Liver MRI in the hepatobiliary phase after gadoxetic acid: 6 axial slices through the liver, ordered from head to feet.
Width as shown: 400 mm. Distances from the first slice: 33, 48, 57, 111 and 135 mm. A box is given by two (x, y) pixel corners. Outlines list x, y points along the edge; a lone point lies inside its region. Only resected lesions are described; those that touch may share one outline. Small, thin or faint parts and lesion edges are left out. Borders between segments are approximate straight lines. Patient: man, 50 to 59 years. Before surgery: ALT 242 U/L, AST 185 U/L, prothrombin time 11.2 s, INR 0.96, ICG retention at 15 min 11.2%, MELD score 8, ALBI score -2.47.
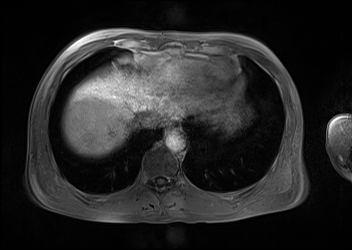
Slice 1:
Shows segments 4, 7 and 8. Liver lesion at (61, 97)-(122, 152), lying in segment 7, 70 mm across on this slice, darker than the surrounding parenchyma.
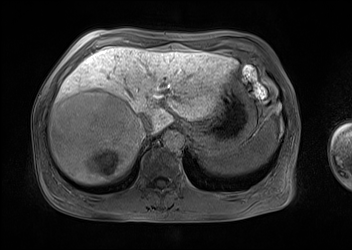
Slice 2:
Shows segments 1, 2, 4, 7 and 8. Liver lesion at (49, 90)-(139, 183), lying in segment 7, longest diameter 112 mm here, hypointense relative to the liver.
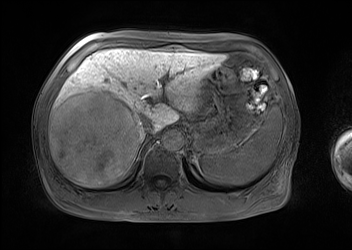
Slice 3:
Shows segments 1, 3, 4, 7 and 8. Liver lesion at (51, 94)-(138, 183), lying in segment 7, longest diameter 105 mm here, hypointense relative to the liver.
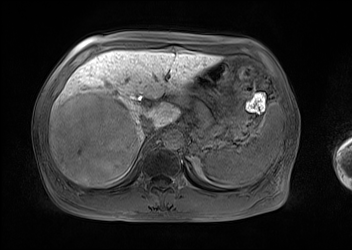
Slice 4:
Shows segments 1, 3, 4, 7 and 8. Liver lesion at (50, 93)-(137, 184), located in segment 7, longest diameter 108 mm here, hypointense to the surrounding liver.
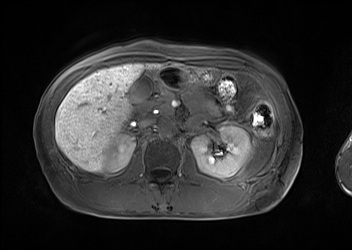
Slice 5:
Shows segments 4, 5 and 6.
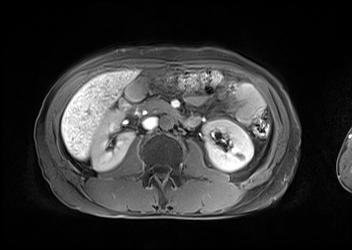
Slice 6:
Shows segments 5 and 6.
Impression: liver lesion in segment 7, partly also segment 6, up to 112 mm across; later resected. Pathology result on record: hepatocellular carcinoma.
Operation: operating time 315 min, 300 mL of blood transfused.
Outcome: no grade B/C post-hepatectomy liver failure.